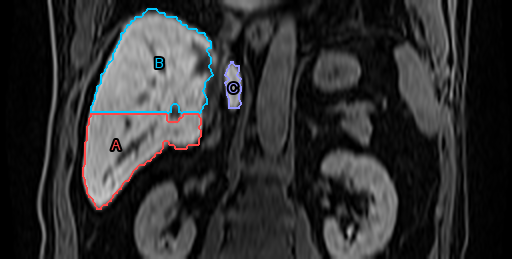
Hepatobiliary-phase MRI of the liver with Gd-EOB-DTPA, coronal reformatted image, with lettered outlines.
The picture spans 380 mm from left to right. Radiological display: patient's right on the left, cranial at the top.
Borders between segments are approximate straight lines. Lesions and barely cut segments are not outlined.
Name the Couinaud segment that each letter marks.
A: segment 5
B: segment 8
C: segment 1